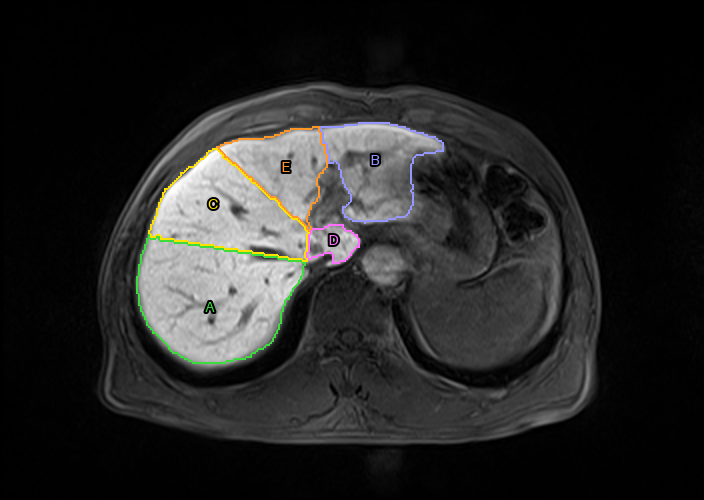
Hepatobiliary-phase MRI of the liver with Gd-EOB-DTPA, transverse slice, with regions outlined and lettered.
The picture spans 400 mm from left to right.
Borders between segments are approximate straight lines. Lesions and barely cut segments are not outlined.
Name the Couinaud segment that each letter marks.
A: S7
B: S3
C: S8
D: S1
E: S4